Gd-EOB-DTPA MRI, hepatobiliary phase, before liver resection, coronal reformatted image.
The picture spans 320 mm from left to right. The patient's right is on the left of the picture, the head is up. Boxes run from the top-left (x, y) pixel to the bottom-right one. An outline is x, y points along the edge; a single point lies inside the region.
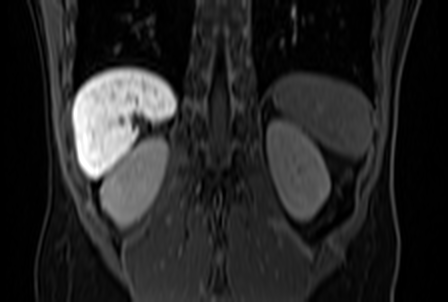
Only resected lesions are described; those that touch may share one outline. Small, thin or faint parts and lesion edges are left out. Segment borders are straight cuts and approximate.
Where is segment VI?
(74, 117) to (165, 175).
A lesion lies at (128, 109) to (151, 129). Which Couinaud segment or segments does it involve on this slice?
Segment VI, extending into segment VII.
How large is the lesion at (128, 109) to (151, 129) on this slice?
About 19 mm.
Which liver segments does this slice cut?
Segments VI and VII.
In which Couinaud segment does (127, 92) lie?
Segment VII.
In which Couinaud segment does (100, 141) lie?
Segment VI.